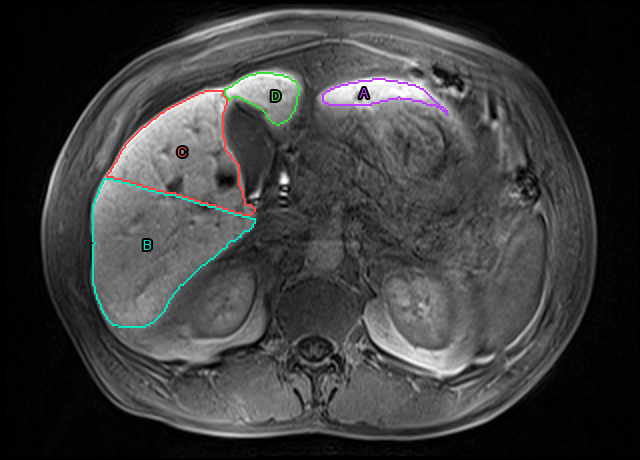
Preoperative liver MRI, hepatobiliary phase (gadoxetate), axial image, with lettered outlines.
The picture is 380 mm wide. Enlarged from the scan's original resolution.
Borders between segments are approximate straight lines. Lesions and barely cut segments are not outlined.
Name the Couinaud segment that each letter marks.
A: segment III (left lateral section, inferior)
B: segment VI (right posterior section, inferior)
C: segment V (right anterior section, inferior)
D: segment IV (left medial section)